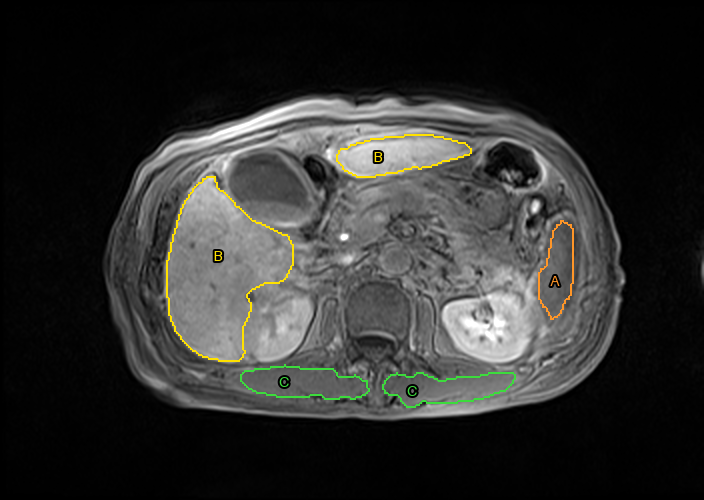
Hepatobiliary-phase MRI of the liver with Gd-EOB-DTPA, transverse slice, with lettered outlines.
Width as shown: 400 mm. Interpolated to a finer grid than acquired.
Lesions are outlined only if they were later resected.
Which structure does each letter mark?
A: spleen
B: liver
C: back muscle group (paraspinal)